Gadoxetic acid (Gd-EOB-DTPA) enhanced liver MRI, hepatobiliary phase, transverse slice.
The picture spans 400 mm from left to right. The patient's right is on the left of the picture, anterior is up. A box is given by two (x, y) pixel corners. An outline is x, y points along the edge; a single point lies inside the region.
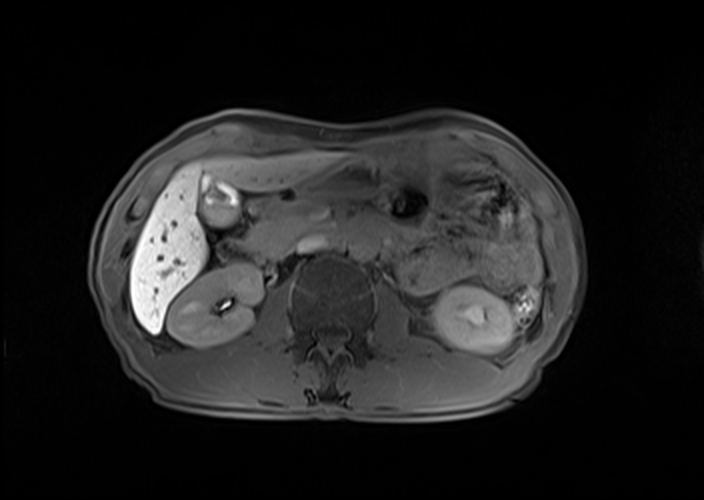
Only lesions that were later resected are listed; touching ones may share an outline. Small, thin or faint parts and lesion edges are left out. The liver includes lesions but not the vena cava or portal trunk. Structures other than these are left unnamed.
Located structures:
- Liver: outline (300, 150) (351, 153) (347, 159) (332, 163) (331, 167) (277, 189) (240, 189) (217, 171) (202, 169) (199, 172) (195, 215) (205, 230) (207, 261) (199, 268) (195, 279) (171, 298) (159, 333) (148, 333) (132, 307) (130, 264) (144, 222) (166, 184) (188, 162) (205, 162) (224, 156) (275, 158)
- Right paraspinal muscle group: (168, 350)-(321, 407)
- Left paraspinal muscle group: (334, 358)-(495, 407)
This slice passes through no resected lesion.